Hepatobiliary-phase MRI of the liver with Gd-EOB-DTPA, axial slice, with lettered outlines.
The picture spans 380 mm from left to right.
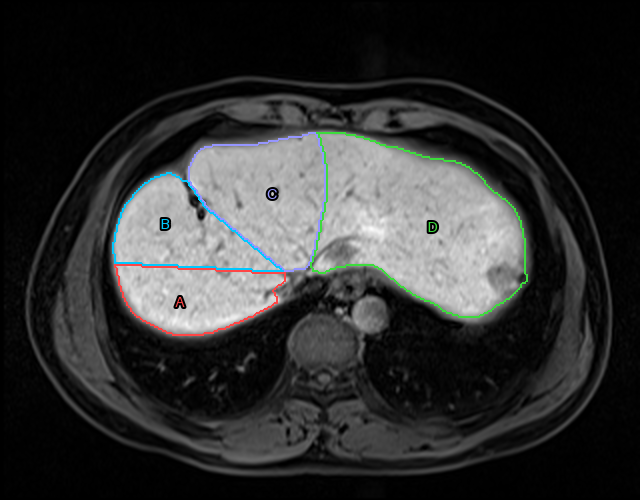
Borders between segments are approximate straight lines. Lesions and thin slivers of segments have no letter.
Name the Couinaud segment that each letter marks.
A: Couinaud segment VII
B: Couinaud segment VIII
C: Couinaud segment IV
D: Couinaud segment II